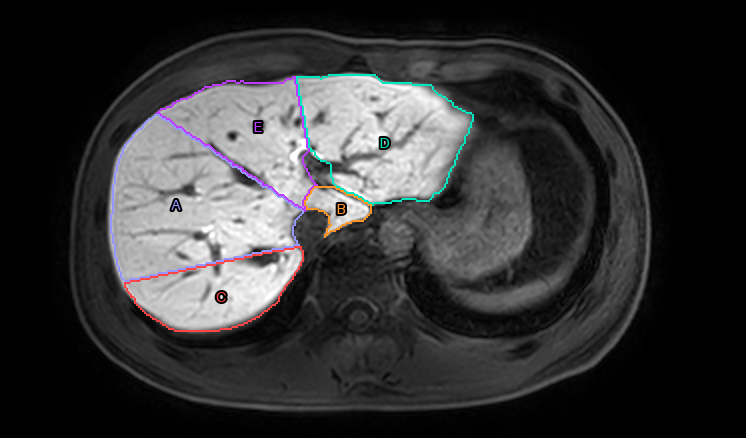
Liver MRI in the hepatobiliary phase after gadoxetic acid, transverse slice, with lettered outlines.
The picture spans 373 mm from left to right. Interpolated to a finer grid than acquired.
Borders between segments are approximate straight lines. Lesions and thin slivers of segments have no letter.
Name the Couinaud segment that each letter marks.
A: segment VIII
B: segment I
C: segment VII
D: segment II
E: segment IV